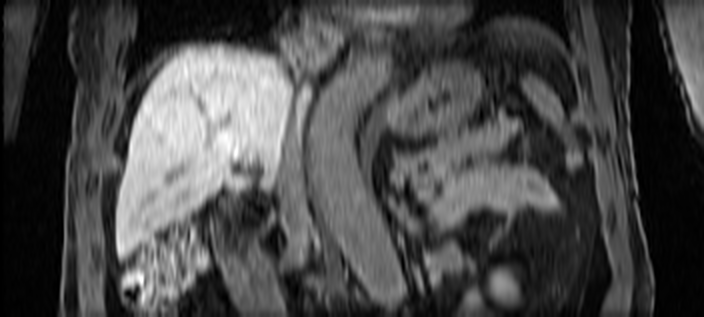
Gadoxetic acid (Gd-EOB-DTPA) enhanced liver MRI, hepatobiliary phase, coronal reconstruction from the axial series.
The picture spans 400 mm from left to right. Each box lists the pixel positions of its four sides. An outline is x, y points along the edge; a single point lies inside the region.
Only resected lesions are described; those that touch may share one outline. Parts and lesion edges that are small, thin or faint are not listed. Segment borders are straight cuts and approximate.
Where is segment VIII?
left=130, top=42, right=291, bottom=142.
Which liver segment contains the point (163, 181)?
Segment V.
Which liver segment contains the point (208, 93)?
Segment VIII.
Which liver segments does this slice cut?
Segments V and VIII.